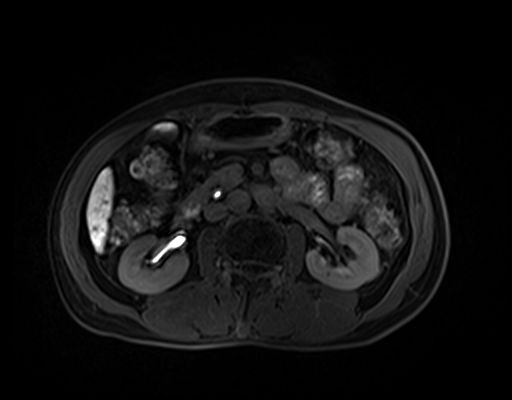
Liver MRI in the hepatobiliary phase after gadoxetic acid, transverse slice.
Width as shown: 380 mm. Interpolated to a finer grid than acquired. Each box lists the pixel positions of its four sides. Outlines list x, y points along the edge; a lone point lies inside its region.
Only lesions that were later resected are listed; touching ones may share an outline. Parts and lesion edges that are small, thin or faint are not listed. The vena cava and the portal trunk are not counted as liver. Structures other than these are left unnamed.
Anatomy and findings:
- Liver: left=88, top=170, right=111, bottom=249
- Right paraspinal muscle group (erector spinae): left=144, top=288, right=239, bottom=335
- Left paraspinal muscle group (erector spinae): left=256, top=292, right=359, bottom=337